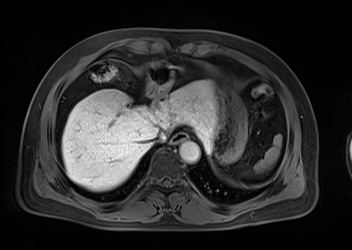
Gd-EOB-DTPA MRI, hepatobiliary phase, before liver resection, axial image.
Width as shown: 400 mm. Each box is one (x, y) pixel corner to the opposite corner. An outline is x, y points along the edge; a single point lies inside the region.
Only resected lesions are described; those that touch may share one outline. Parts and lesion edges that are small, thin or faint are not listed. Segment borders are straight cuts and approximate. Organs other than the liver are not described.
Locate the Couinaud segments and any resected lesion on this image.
Segment II occupies (154, 81) to (219, 153). Segment IV: outline 152,101 153,101 154,107 157,114 157,117 161,127 161,128 158,129 156,128 155,130 135,109 135,107 137,107 138,105 143,105 147,109 151,105. Segment VII lies at (62, 142) to (154, 191). Segment VIII occupies outline 104,89 117,89 128,104 133,107 138,114 156,131 156,137 146,141 61,148 64,127 73,107 88,95. The liver lesion is seen at (153, 103) to (160, 108), lying in segment II, measuring 10 mm on this slice, hypointense relative to the liver.